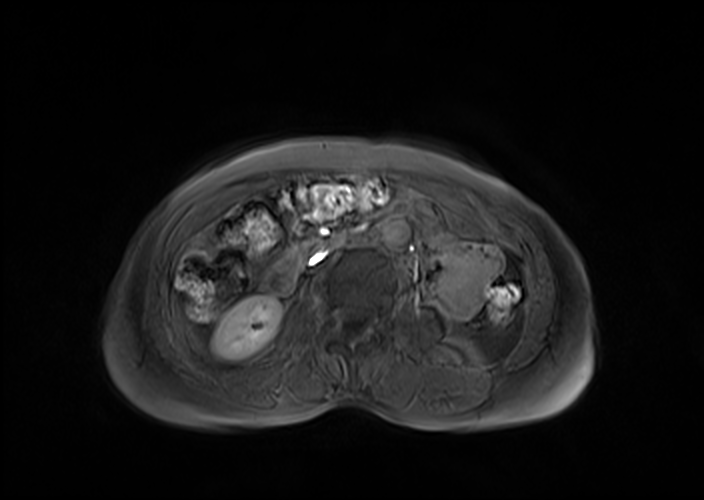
Preoperative liver MRI, hepatobiliary phase (gadoxetate), axial slice.
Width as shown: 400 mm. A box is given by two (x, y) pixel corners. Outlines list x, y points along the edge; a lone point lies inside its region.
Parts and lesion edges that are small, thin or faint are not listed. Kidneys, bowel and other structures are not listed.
The right paraspinal muscle group (erector spinae) is seen at (304, 375). Left paraspinal muscle group (erector spinae): (395, 368).